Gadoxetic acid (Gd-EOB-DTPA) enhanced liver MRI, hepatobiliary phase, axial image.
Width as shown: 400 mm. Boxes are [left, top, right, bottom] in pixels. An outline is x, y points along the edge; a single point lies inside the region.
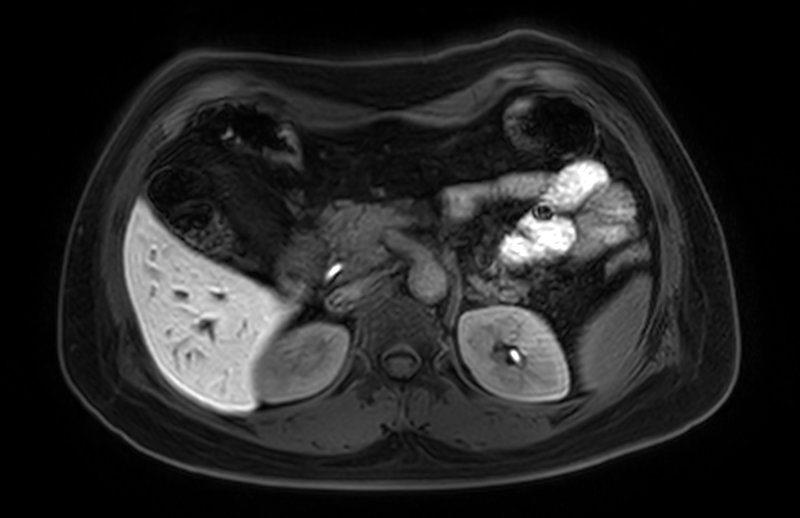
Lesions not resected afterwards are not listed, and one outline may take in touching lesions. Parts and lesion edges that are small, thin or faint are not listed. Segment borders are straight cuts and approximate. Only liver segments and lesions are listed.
Segment 5 occupies outline 138,202 145,204 153,219 184,248 251,280 267,290 275,301 170,299 132,303 124,275 124,238. Segment 6 is seen at [134, 300, 281, 411].
No resected lesion lies on this slice.